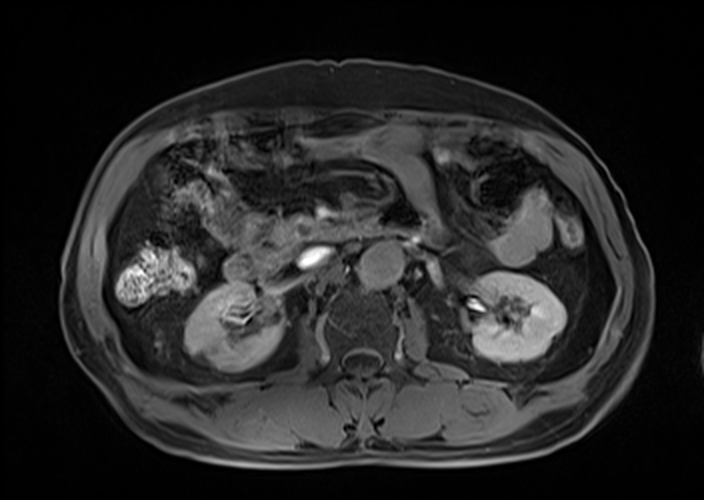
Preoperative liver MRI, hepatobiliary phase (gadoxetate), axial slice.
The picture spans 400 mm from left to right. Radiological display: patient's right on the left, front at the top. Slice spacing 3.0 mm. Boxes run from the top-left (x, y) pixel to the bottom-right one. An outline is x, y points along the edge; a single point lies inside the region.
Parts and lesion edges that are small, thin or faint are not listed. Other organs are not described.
Located structures:
- Right back muscle group (paraspinal): outline 276,390 319,390 327,394 330,402 338,394 347,394 357,400 359,415 353,425 345,428 341,445 318,447 300,441 291,451 242,449 216,427 220,408 244,396
- Left back muscle group (paraspinal): outline 432,386 503,390 521,412 521,421 501,437 465,445 450,445 443,433 417,441 384,439 382,424 376,423 370,411 372,400 378,394 397,398 406,390